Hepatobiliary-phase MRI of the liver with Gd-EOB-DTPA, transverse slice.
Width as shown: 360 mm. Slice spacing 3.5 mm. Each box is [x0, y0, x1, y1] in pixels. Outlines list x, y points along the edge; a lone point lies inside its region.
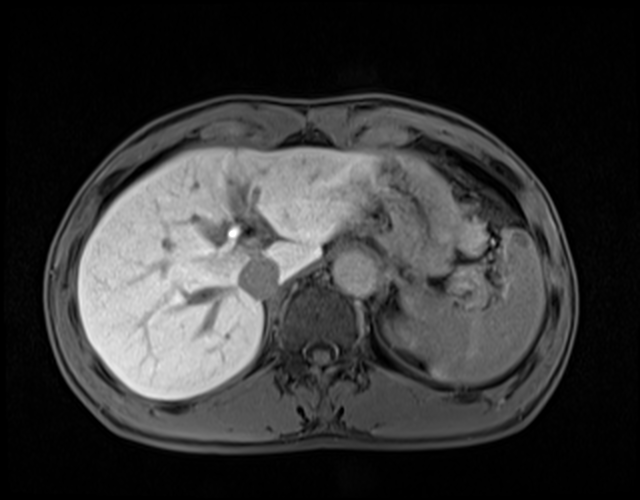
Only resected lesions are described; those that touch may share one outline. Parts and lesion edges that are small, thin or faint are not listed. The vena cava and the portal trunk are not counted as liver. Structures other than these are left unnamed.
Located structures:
- Liver: [72, 146, 383, 399]
- Spleen: outline 514,228 529,236 541,264 543,307 527,347 493,379 434,381 430,368 440,353 438,336 431,323 400,307 400,296 413,288 444,308 489,314 504,301 504,234
No resected lesion lies on this slice.